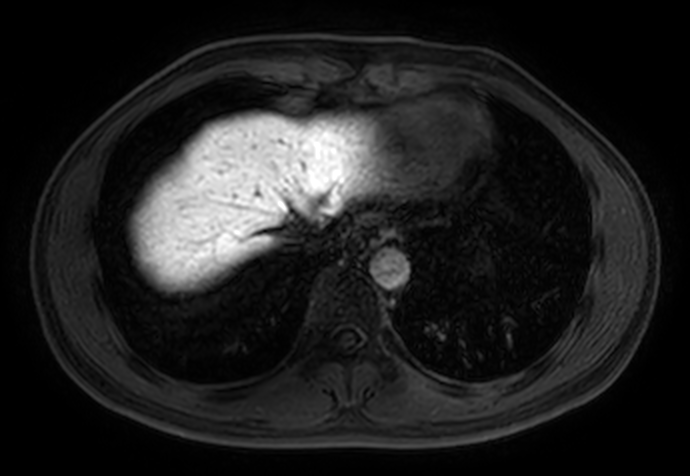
Preoperative liver MRI, hepatobiliary phase (gadoxetate), axial slice.
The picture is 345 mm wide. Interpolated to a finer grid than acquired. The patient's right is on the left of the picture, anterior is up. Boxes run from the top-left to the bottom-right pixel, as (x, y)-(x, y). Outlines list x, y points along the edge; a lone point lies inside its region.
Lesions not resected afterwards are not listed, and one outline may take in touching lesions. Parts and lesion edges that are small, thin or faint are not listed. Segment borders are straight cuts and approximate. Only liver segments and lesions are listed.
Segment II (left lateral section, superior): (322, 120)-(377, 211). Segment IV (left medial section) is seen at outline (252, 114) (271, 114) (298, 124) (323, 122) (323, 193) (313, 205) (300, 209) (284, 201) (208, 131) (218, 122). Segment VII (right posterior section, superior) is seen at (138, 234)-(267, 287). Segment VIII (right anterior section, superior) lies at outline (206, 130) (285, 202) (283, 217) (275, 225) (247, 235) (138, 243) (134, 237) (134, 218) (152, 184).
No resected lesion lies on this slice.